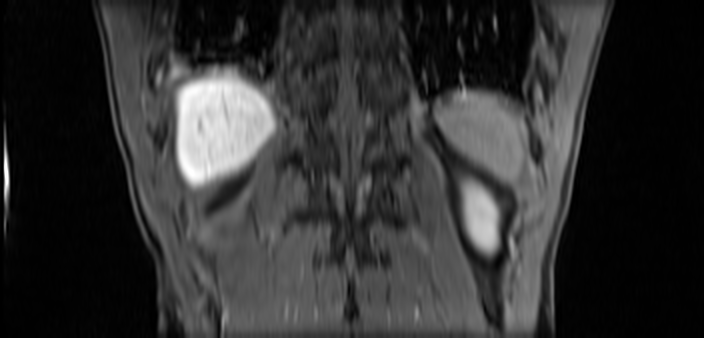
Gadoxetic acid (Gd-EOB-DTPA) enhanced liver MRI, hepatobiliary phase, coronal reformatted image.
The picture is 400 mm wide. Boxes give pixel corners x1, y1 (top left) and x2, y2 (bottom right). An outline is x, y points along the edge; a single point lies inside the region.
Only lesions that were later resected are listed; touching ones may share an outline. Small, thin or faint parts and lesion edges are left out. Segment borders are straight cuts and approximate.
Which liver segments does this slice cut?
Segments VI and VII.
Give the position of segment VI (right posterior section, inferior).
Outline 179,116 274,116 275,125 271,135 251,154 248,163 221,173 218,179 206,179 204,184 187,184 176,157 174,133.
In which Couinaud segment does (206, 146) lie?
Segment VI (right posterior section, inferior).
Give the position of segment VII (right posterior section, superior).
Outline 203,79 240,79 257,95 265,96 269,115 180,115 180,91 184,85 200,85.